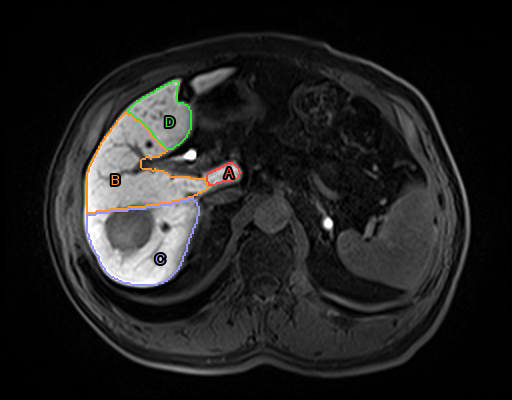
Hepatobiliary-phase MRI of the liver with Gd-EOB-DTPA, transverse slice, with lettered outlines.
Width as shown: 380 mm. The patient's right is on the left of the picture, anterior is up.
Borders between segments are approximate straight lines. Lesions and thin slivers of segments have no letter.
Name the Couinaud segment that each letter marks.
A: segment I
B: segment V
C: segment VI
D: segment IV